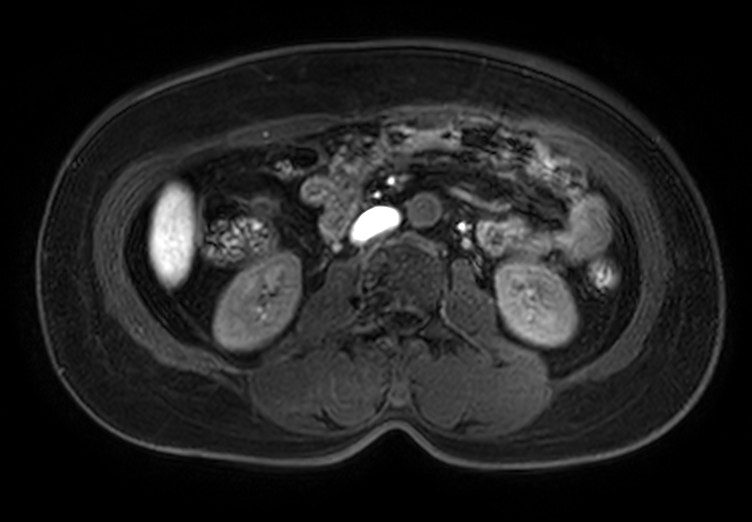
Preoperative liver MRI, hepatobiliary phase (gadoxetate), axial image.
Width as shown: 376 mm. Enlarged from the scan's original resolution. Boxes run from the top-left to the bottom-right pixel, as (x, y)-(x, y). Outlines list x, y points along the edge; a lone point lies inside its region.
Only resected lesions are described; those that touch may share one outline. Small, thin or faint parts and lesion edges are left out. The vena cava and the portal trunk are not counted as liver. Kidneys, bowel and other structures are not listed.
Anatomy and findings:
- Liver: (152, 186)-(191, 283)
- Right paraspinal musculature: (252, 348)-(385, 431)
- Left paraspinal musculature: (412, 350)-(549, 429)
No resected lesion lies on this slice.